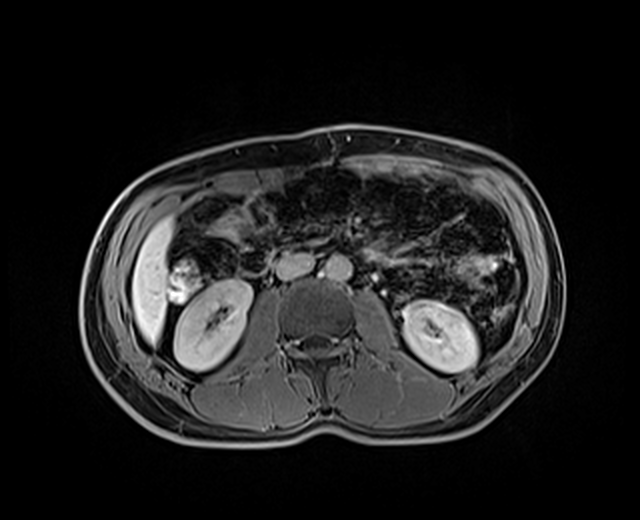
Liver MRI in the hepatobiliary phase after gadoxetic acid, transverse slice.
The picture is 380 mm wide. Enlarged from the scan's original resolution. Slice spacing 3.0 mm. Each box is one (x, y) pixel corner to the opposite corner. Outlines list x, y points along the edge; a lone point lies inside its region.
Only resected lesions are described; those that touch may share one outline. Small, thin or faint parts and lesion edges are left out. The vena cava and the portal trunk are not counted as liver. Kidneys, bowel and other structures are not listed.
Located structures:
- Liver: (132, 216) to (173, 345)
- Right back muscle group (paraspinal): (194, 368) to (315, 429)
- Left back muscle group (paraspinal): (326, 362) to (453, 423)
No lesion that was later resected is cut by this slice.